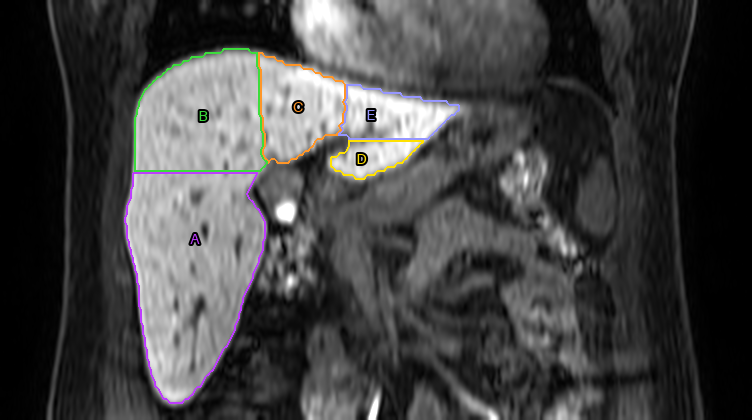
Hepatobiliary-phase MRI of the liver with Gd-EOB-DTPA, coronal reformatted image, with lettered outlines.
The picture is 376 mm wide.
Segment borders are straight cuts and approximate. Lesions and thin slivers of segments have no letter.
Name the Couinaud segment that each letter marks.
A: segment V
B: segment VIII
C: segment IV
D: segment III
E: segment II